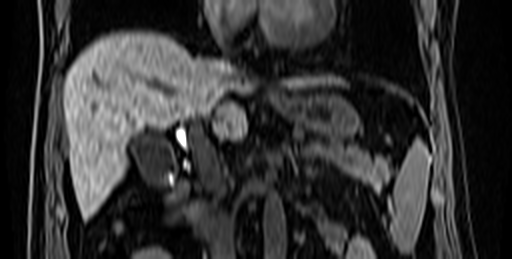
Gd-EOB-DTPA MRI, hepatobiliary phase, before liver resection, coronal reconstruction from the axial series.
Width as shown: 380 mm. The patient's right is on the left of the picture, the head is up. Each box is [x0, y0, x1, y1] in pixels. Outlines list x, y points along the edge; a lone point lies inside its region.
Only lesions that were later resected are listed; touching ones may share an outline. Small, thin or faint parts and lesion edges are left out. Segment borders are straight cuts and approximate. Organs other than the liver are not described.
Segment 1 lies at outline 225,93 235,97 245,114 247,132 240,141 221,141 212,128 212,118 204,116 202,112. Segment 2 occupies outline 230,69 235,77 238,77 241,81 249,82 251,87 248,92 243,92 240,96 231,96 226,92 and outline 291,77 340,77 343,83 342,84 319,84 316,88 289,88 284,82 288,81. Segment 4 is seen at outline 173,40 195,61 223,61 229,69 229,75 225,92 213,104 209,104 201,112 195,112 193,116 179,116 177,120 164,124 170,116 172,104 170,82. Segment 5 occupies outline 66,121 163,122 163,128 152,128 147,124 138,133 131,134 125,146 127,164 119,180 88,218 82,217 74,189. Segment 8 is seen at outline 125,28 146,28 148,32 162,32 171,41 171,104 167,120 66,120 64,86 74,61 84,49 88,49 95,40 99,40 107,32 123,32.